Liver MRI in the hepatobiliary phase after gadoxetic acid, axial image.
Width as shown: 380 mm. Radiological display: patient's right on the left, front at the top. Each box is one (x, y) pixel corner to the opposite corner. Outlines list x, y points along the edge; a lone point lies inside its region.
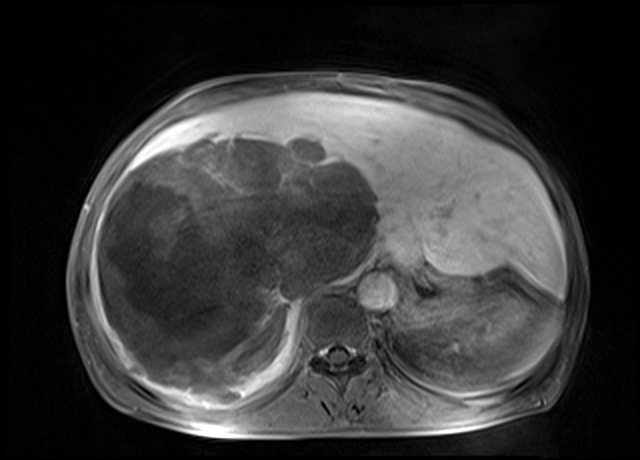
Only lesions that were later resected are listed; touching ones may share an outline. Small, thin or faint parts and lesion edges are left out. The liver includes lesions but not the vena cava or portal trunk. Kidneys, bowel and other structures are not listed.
Liver: (90, 94) to (567, 407). The spleen is seen at (394, 288) to (559, 385). The hepatic lesion occupies (96, 134) to (381, 405), 182 mm across on this slice, hypointense relative to the liver.